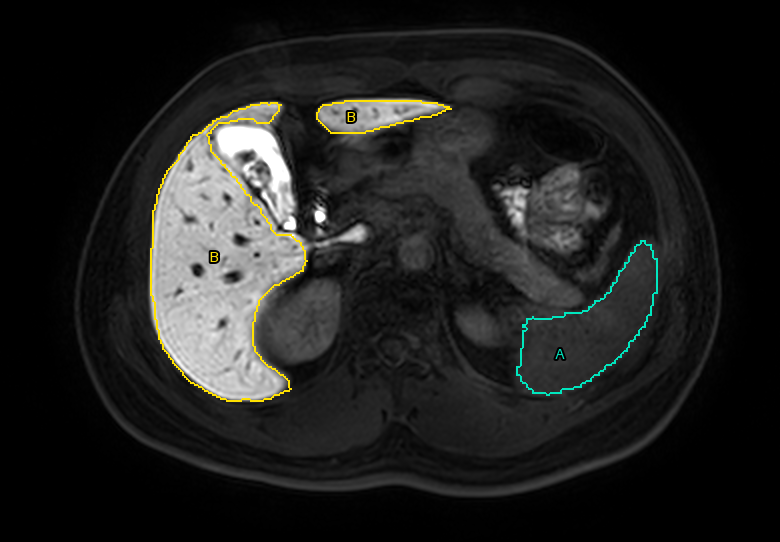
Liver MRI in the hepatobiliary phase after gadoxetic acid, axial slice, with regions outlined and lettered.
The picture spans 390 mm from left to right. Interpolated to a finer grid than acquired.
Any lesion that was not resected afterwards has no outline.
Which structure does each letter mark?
A: spleen
B: liver